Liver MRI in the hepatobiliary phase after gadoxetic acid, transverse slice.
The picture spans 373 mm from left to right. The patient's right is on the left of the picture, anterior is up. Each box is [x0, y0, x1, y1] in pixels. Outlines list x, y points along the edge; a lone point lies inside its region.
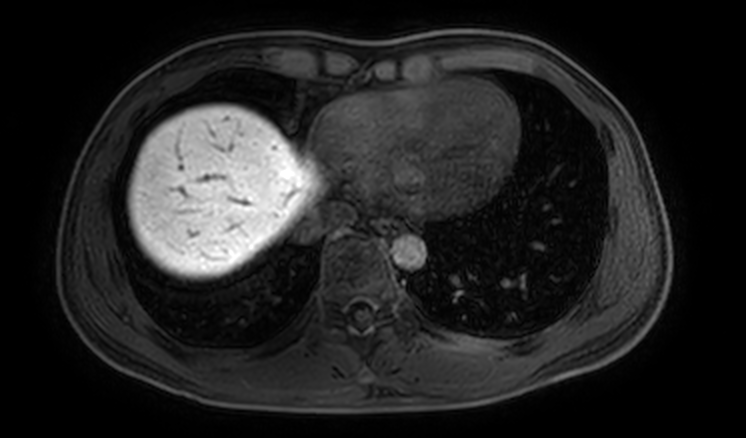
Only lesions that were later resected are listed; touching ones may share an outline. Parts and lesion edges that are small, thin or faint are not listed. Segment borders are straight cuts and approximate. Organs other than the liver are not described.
{"segment IV": "outline 196,106 245,106 281,126 303,166 309,203 306,205 164,119", "segment VII": "outline 248,252 255,253 231,275 216,279 215,281 186,279 183,275 178,275 170,271 177,270 178,268 185,268 186,266 193,266 200,262 217,262 218,260 233,258 234,256 247,254", "segment VIII": "outline 164,120 305,202 307,209 297,225 267,249 167,271 156,265 140,249 132,231 126,180 146,134"}